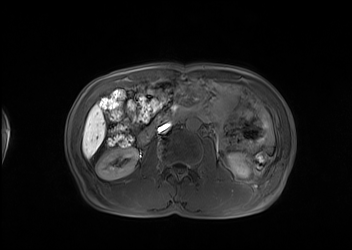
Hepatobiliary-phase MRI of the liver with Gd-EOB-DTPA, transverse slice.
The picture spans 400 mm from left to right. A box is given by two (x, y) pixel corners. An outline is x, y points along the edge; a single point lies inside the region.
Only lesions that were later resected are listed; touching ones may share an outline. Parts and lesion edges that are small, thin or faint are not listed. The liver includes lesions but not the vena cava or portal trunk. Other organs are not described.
The liver lies at outline (95, 104) (100, 107) (103, 113) (106, 125) (105, 136) (92, 156) (87, 159) (82, 150) (83, 130) (88, 112). The right paraspinal muscle group (erector spinae) occupies outline (151, 179) (155, 180) (159, 184) (161, 182) (165, 182) (173, 188) (173, 195) (163, 208) (146, 210) (125, 208) (109, 199) (106, 195) (107, 189). The left paraspinal muscle group (erector spinae) lies at outline (202, 180) (222, 183) (240, 183) (247, 186) (252, 193) (245, 203) (226, 210) (206, 211) (198, 208) (188, 208) (186, 206) (186, 202) (182, 200) (183, 188) (191, 183) (197, 186).
No resected lesion lies on this slice.